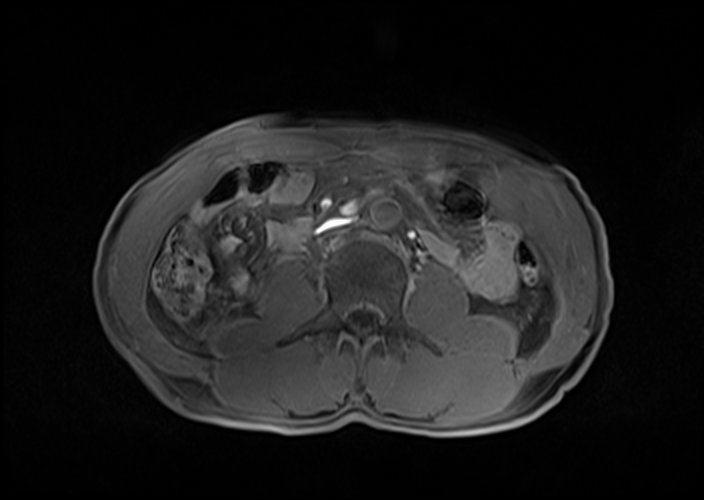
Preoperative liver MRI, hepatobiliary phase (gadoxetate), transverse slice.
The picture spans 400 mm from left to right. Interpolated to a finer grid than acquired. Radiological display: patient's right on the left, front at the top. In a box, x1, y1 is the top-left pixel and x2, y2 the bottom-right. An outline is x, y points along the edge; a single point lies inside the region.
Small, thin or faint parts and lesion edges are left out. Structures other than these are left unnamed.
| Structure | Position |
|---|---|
| right paraspinal muscle group (erector spinae) | x1=216 y1=344 x2=351 y2=415 |
| left paraspinal muscle group (erector spinae) | x1=364 y1=348 x2=507 y2=425 |